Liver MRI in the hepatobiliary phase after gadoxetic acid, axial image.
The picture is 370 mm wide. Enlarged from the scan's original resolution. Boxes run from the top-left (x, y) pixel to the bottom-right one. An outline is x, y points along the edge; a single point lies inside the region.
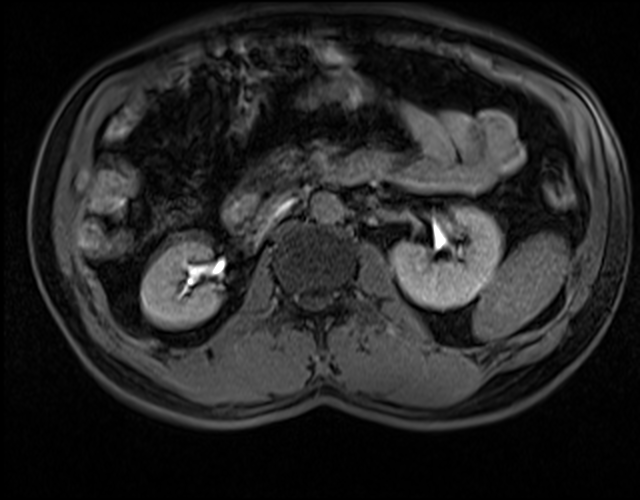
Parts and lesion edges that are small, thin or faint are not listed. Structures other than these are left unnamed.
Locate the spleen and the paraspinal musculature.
The spleen occupies outline 544,238 555,240 563,250 563,271 547,299 505,335 476,335 474,320 480,296 486,293 486,288 492,285 492,280 500,275 500,270 514,254 519,254 530,242. The right paraspinal musculature occupies outline 282,326 309,336 315,356 305,366 311,375 293,393 270,391 267,401 226,401 188,393 166,377 170,358 185,360 197,350 209,362 214,348 232,338 267,328 275,340. The left paraspinal musculature occupies outline 348,322 391,330 417,346 426,358 432,354 463,356 481,370 479,381 473,389 439,401 400,401 381,391 352,393 343,381 338,381 342,372 332,363 332,356 328,353 328,336.